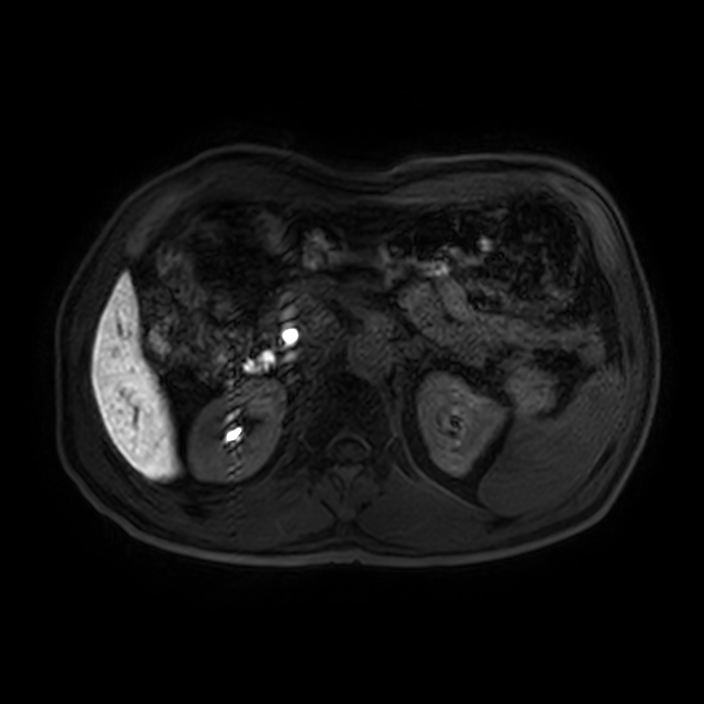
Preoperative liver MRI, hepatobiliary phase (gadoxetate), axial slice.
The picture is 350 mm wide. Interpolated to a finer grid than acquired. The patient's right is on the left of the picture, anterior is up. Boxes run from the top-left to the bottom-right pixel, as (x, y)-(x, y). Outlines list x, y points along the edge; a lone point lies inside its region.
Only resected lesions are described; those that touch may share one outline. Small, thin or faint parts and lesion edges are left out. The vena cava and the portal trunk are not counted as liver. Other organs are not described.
The liver is seen at (92, 272)-(175, 477). The spleen occupies outline (606, 370) (617, 374) (617, 417) (589, 467) (571, 485) (529, 509) (502, 511) (488, 507) (482, 501) (484, 480) (506, 455) (512, 436) (520, 428) (535, 428) (536, 424) (559, 418) (578, 399) (580, 388) (592, 376). The right paraspinal muscle group lies at (292, 510). The left paraspinal muscle group is seen at (356, 472)-(481, 545).
No lesion that was later resected is cut by this slice.